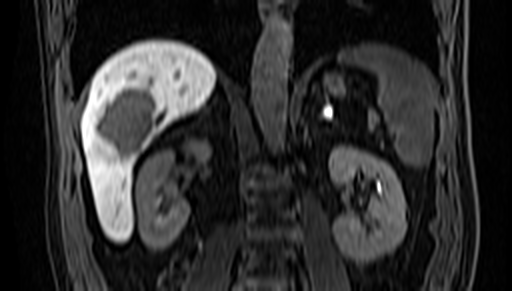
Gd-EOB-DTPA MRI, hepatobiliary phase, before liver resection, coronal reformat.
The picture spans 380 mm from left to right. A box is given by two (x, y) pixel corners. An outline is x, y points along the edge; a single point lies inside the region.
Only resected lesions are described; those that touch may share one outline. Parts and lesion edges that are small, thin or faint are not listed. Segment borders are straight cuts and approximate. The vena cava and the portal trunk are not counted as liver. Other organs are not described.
Located structures:
- Liver: outline (139, 40) (178, 40) (180, 44) (188, 44) (207, 57) (215, 79) (209, 95) (196, 112) (187, 112) (179, 120) (173, 120) (147, 142) (142, 153) (137, 154) (131, 166) (133, 221) (127, 237) (116, 241) (106, 233) (98, 217) (82, 140) (82, 118) (98, 69) (110, 57)
- Spleen: outline (351, 44) (388, 44) (427, 69) (433, 82) (433, 140) (420, 169) (411, 169) (404, 160) (396, 130) (380, 103) (386, 95) (380, 87) (384, 69) (340, 59)
- Lesion: (98, 89)-(155, 157); located in segment 6, extending into segment 7; longest diameter 55 mm here; darker than the surrounding parenchyma